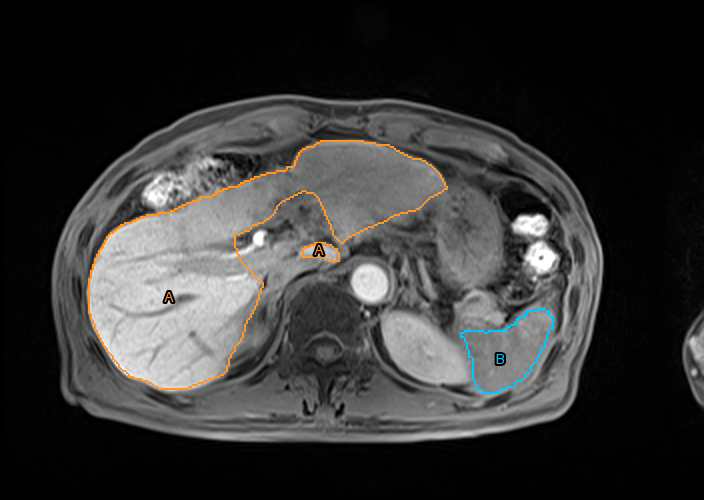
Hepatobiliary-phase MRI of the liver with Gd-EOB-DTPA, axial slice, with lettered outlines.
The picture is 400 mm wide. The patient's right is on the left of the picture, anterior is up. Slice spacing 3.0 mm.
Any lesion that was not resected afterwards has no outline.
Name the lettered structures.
A: liver
B: spleen